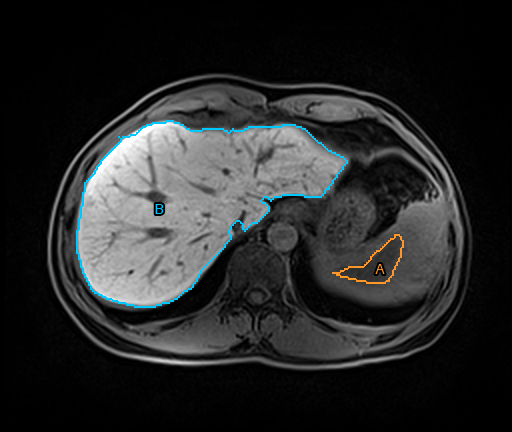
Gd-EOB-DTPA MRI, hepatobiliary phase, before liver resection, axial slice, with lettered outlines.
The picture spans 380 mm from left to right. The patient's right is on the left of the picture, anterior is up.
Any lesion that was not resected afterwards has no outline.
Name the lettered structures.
A: spleen
B: liver